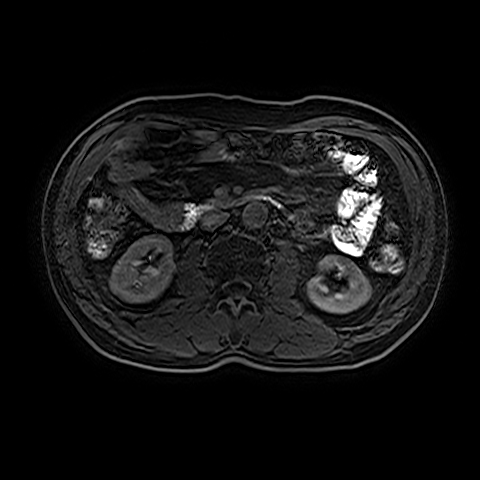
Liver MRI in the hepatobiliary phase after gadoxetic acid, transverse slice.
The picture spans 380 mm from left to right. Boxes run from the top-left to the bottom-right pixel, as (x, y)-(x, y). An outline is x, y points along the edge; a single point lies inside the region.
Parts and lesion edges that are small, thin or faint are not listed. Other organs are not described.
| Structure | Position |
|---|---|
| right paraspinal musculature | (136, 304)-(231, 351) |
| left paraspinal musculature | (244, 311)-(337, 358) |